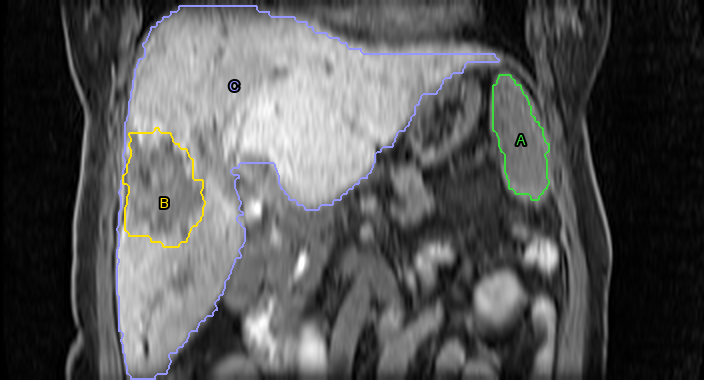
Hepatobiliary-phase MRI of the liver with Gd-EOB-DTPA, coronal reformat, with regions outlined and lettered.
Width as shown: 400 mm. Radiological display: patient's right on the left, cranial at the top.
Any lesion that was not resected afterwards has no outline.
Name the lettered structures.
A: spleen
B: liver lesion (later resected)
C: liver